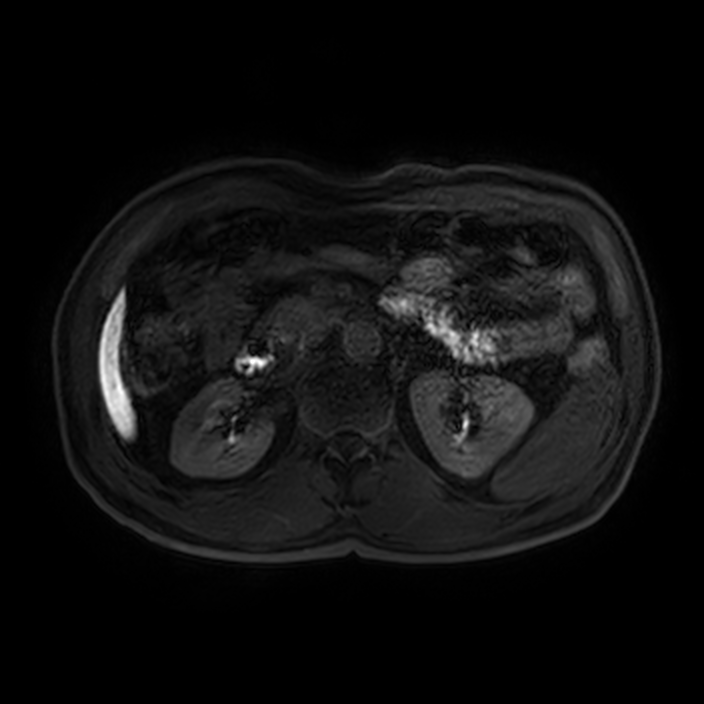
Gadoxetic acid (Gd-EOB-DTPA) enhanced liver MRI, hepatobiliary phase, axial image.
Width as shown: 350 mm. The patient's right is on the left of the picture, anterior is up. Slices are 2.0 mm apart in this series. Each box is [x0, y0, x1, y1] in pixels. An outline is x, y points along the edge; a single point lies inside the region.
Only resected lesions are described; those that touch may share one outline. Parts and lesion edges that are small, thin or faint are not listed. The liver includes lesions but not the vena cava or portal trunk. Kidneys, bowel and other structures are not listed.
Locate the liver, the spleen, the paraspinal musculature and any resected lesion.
Liver: outline 124,290 123,309 121,310 121,319 119,320 119,337 117,338 117,375 119,376 121,389 127,398 127,403 133,414 133,431 131,435 127,437 118,431 110,415 110,410 106,403 106,396 104,395 102,374 100,373 100,348 102,347 104,326 108,321 108,316 116,300. Spleen: outline 578,394 595,394 601,400 599,445 589,450 583,463 567,479 554,481 529,497 502,497 494,487 494,478 520,455 520,450 530,443 530,436 548,418 553,418 566,400 577,398. The right paraspinal musculature occupies outline 298,468 329,474 337,480 337,497 332,501 329,495 323,496 323,501 335,508 327,525 283,539 258,539 222,533 204,523 204,510 257,498. The left paraspinal musculature lies at outline 394,466 419,474 434,492 452,504 495,518 493,531 457,539 416,539 372,527 364,515 364,506 371,504 372,498 362,497 356,484 366,472 387,472.